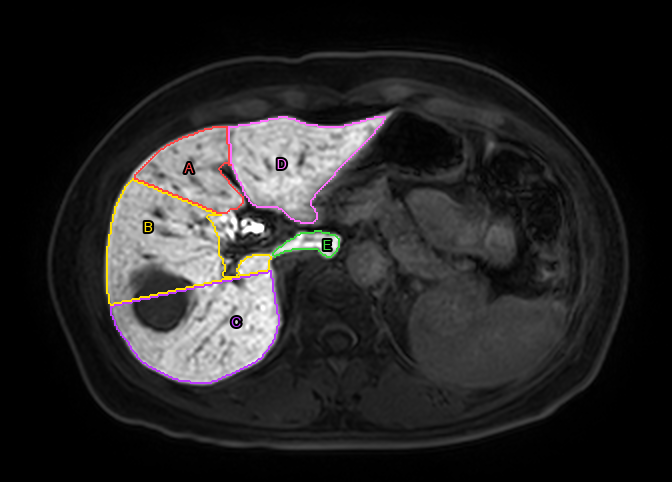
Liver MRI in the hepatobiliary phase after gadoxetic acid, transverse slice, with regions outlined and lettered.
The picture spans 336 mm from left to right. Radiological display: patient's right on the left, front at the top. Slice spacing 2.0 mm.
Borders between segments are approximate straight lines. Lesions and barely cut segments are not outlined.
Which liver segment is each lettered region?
A: segment 4
B: segment 5
C: segment 6
D: segment 3
E: segment 1